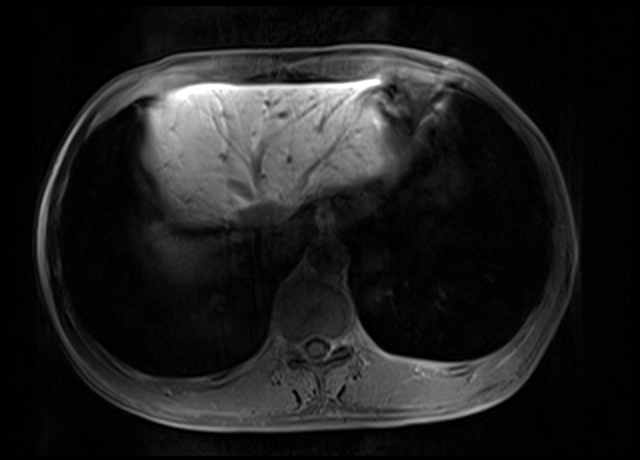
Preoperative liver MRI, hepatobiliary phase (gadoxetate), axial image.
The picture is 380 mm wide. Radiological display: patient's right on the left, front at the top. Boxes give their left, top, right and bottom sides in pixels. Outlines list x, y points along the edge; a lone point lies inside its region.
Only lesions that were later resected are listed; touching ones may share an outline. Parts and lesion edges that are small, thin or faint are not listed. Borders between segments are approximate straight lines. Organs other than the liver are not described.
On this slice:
- Segment II (left lateral section, superior): outline (348, 82) (377, 82) (377, 85) (364, 87) (361, 95) (375, 106) (381, 118) (383, 141) (391, 154) (391, 165) (385, 171) (359, 181) (312, 191) (297, 203) (284, 205) (273, 199) (264, 199) (248, 86)
- Segment IV (left medial section): outline (196, 84) (247, 86) (263, 199) (254, 201) (245, 191) (208, 167) (178, 137) (158, 109) (158, 102) (170, 92)
- Segment VIII (right anterior section, superior): outline (154, 106) (177, 137) (208, 168) (245, 192) (253, 203) (233, 215) (215, 219) (184, 219) (174, 215) (162, 199) (160, 186) (144, 159) (144, 148) (150, 135) (150, 110)
This slice passes through no resected lesion.